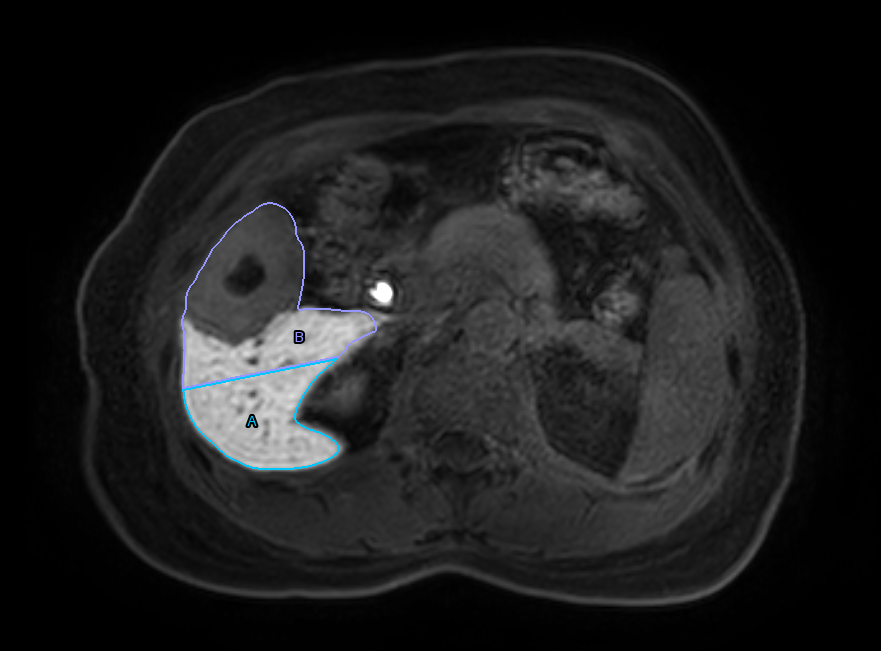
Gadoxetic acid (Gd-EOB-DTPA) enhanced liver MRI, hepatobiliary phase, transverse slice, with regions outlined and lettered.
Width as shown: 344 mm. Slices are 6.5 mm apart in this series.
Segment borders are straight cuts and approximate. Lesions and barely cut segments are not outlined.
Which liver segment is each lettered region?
A: segment VI
B: segment V